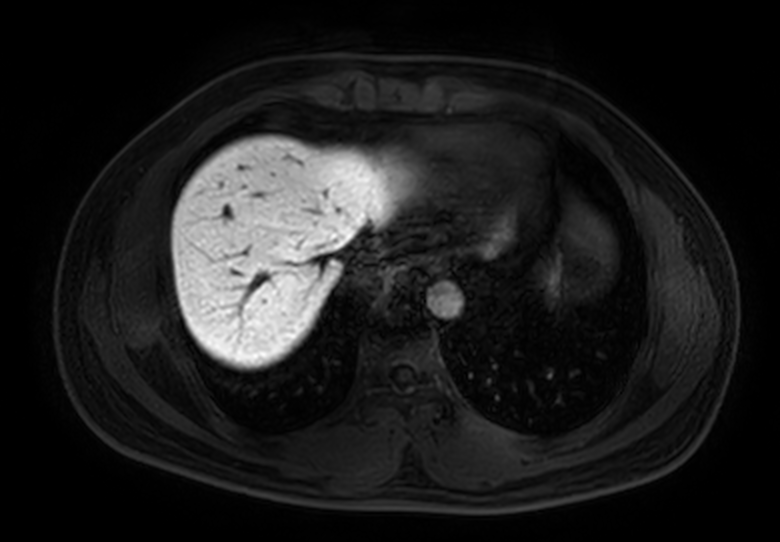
Gadoxetic acid (Gd-EOB-DTPA) enhanced liver MRI, hepatobiliary phase, transverse slice.
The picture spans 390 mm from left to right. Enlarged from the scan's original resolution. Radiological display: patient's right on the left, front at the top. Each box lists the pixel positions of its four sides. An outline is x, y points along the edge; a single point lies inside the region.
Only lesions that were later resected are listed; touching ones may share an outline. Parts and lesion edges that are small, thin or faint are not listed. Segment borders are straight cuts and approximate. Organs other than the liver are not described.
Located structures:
- Segment II: (361, 190)
- Segment IV: (296, 171)
- Segment VII: (243, 320)
- Segment VIII: (229, 223)
No lesion that was later resected is cut by this slice.